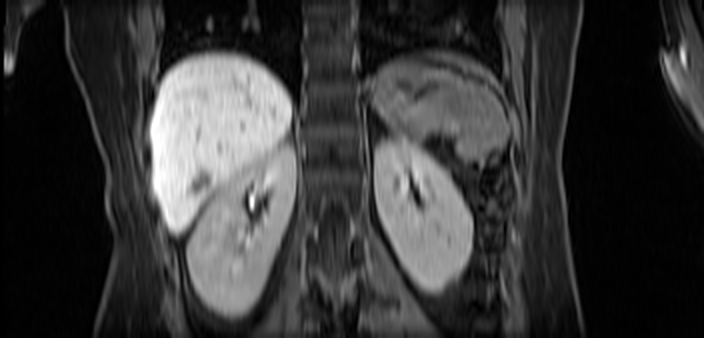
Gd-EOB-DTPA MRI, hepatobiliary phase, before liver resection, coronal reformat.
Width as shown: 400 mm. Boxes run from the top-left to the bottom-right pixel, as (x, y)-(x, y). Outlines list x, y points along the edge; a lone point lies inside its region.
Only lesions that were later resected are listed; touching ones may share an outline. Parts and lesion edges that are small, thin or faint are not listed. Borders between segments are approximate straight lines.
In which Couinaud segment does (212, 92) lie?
Segment VII.
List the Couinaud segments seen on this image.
Segments VI and VII.
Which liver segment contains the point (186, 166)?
Segment VI.